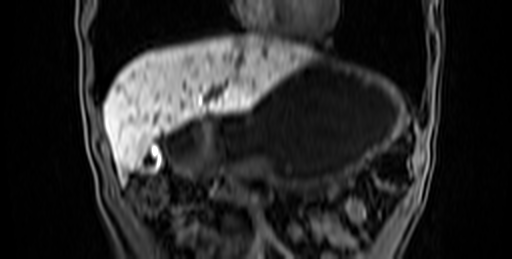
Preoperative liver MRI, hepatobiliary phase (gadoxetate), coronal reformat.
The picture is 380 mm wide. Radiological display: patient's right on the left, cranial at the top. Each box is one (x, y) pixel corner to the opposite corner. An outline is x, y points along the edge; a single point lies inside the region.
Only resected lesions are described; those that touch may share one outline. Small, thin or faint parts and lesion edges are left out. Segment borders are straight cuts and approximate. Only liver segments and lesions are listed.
S2: (239, 62). S3 lies at (231, 100). S4 lies at (185, 92). S5 is seen at (129, 133). S8 is seen at (138, 89).